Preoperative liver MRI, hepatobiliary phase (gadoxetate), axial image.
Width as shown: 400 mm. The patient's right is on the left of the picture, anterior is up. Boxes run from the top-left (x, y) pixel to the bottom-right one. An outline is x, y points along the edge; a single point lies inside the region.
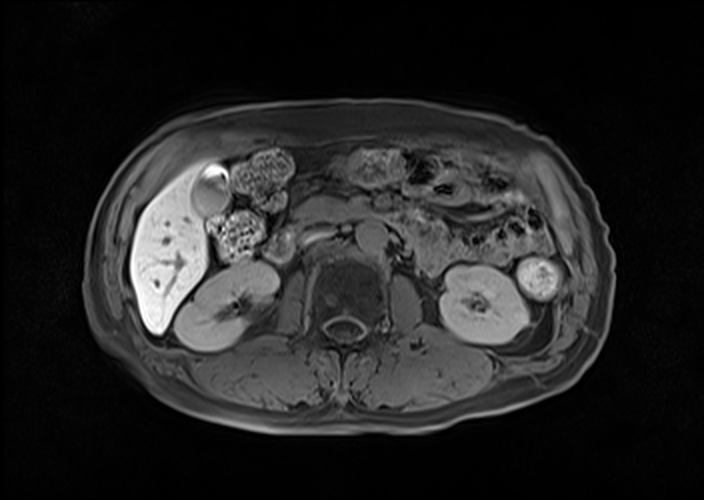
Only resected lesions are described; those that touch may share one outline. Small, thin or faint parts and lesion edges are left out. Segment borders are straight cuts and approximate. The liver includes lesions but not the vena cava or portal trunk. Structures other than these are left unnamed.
{"liver": "outline 216,154 227,155 202,165 191,190 191,207 199,216 207,236 205,271 181,300 165,331 152,333 144,325 136,288 130,281 130,258 138,220 164,188 198,160", "right paraspinal muscle group (erector spinae)": "(196, 348) to (335, 409)", "left paraspinal muscle group (erector spinae)": "(344, 348) to (487, 407)"}